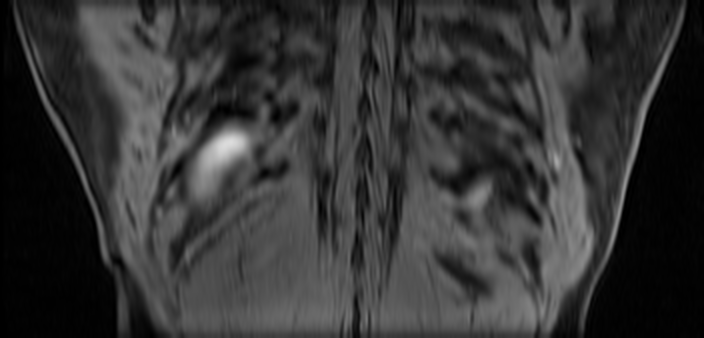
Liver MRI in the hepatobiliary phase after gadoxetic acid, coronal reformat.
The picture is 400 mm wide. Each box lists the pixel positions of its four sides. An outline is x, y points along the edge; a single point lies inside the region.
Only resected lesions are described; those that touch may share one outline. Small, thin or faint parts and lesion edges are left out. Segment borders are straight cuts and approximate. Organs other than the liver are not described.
Segment VI is seen at (208, 179).
No lesion that was later resected is cut by this slice.